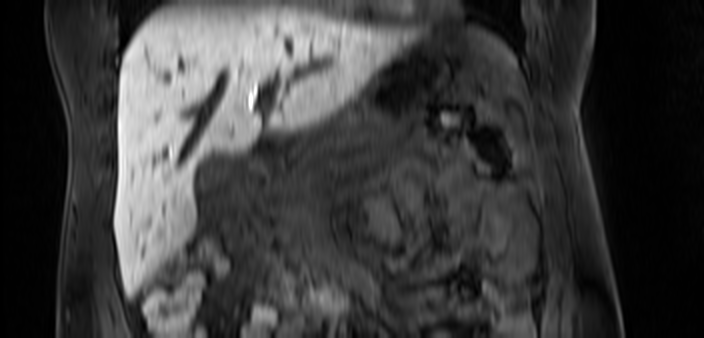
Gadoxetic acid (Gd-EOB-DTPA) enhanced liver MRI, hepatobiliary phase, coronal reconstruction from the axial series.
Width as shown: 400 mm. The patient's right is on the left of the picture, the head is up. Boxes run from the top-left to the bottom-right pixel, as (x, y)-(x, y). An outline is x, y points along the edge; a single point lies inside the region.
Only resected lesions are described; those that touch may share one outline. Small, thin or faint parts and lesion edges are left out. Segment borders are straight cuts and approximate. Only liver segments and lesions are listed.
{"Couinaud segment II": "outline (298, 11) (328, 16) (331, 21) (360, 21) (362, 26) (414, 26) (417, 35) (381, 62) (359, 85) (358, 94) (288, 94) (290, 85) (282, 80)", "Couinaud segment III": "outline (277, 95) (353, 95) (353, 98) (347, 99) (325, 120) (315, 120) (312, 126) (289, 126) (286, 131) (273, 131) (270, 117)", "Couinaud segment IV": "outline (248, 0) (288, 5) (297, 11) (297, 19) (295, 30) (289, 33) (282, 79) (269, 78) (257, 85) (253, 109) (263, 117) (257, 146) (227, 147) (232, 64) (248, 40)", "Couinaud segment V": "outline (118, 127) (225, 127) (225, 146) (205, 152) (191, 180) (197, 207) (195, 225) (183, 246) (163, 258) (141, 281) (141, 289) (134, 295) (125, 295) (122, 289) (118, 239) (112, 220) (116, 215) (120, 162)", "Couinaud segment VIII": "outline (168, 0) (247, 0) (247, 40) (243, 43) (243, 51) (231, 64) (225, 126) (118, 126) (120, 70) (126, 48) (148, 17) (154, 11) (160, 11)"}
This slice passes through no resected lesion.